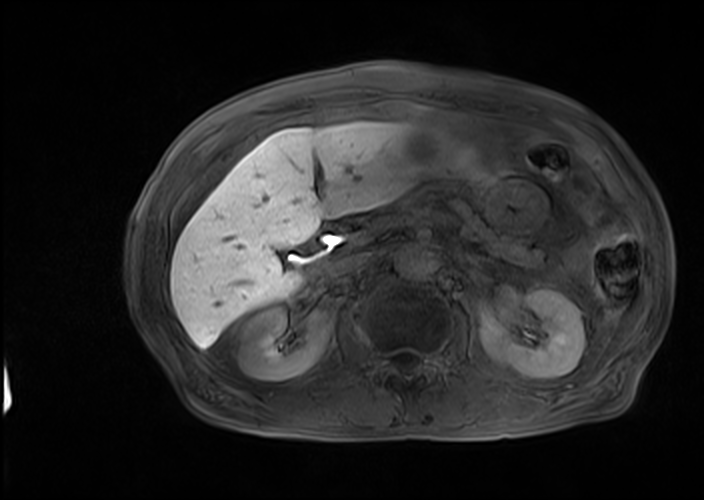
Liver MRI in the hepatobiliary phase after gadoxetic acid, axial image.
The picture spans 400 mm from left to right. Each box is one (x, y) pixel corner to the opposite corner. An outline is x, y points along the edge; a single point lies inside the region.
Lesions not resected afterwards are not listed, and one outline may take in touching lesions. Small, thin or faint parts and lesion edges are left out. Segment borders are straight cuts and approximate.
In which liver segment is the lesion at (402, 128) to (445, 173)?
Segment III.
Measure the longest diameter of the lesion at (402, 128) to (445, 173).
About 27 mm.
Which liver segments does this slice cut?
Segments III, IV, V and VI.
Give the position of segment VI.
(170, 268) to (303, 347).
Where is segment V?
Outline 236,166 311,237 297,245 278,249 275,255 279,267 170,267 180,234.
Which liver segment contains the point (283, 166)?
Segment IV.
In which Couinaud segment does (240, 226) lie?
Segment V.